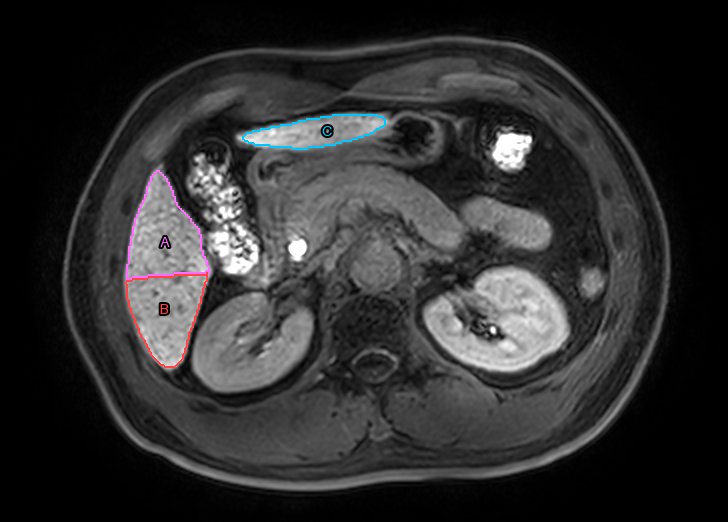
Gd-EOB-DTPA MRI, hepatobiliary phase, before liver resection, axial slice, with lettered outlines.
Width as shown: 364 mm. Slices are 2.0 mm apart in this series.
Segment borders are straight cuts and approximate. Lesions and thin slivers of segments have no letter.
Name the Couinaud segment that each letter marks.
A: segment V (right anterior section, inferior)
B: segment VI (right posterior section, inferior)
C: segment III (left lateral section, inferior)